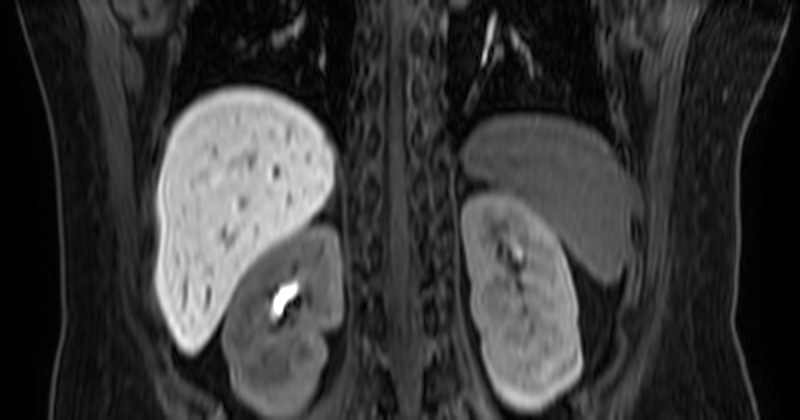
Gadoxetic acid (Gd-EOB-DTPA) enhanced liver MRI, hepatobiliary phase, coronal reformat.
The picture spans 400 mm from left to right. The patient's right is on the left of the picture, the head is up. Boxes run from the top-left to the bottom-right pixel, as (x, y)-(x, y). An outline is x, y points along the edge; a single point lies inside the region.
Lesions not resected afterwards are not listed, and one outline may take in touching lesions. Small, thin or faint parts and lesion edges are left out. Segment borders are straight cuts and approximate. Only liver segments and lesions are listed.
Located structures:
- Segment 6: (156, 168)-(333, 351)
- Segment 7: (162, 88)-(333, 167)
This slice passes through no resected lesion.